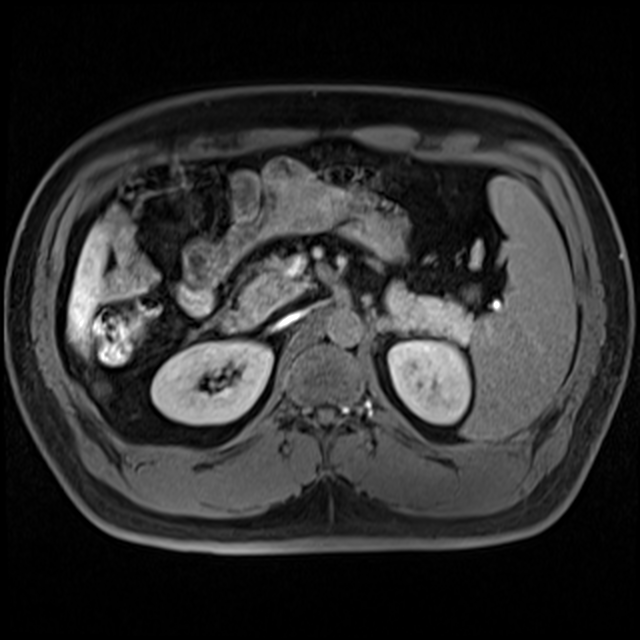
Gd-EOB-DTPA MRI, hepatobiliary phase, before liver resection, axial image.
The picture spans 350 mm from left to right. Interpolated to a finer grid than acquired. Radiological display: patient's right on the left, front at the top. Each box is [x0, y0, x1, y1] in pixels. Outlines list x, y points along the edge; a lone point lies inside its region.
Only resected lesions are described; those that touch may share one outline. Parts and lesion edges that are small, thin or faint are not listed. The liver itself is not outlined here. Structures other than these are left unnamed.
The spleen occupies outline 500,176 521,184 555,226 573,292 575,337 561,383 523,425 499,437 466,439 462,430 478,401 472,332 482,318 501,314 508,303 512,234 492,209 490,197 490,186. Right paraspinal musculature: outline 266,434 277,436 282,448 291,446 296,438 313,440 315,479 304,483 299,495 276,501 263,513 239,517 170,513 144,507 132,497 134,474 140,466 177,462 199,472 243,454. The left paraspinal musculature occupies outline 350,436 370,446 385,436 452,470 460,467 456,460 478,454 523,456 535,487 517,503 487,515 400,513 365,489 356,493 354,482 338,473 338,444.